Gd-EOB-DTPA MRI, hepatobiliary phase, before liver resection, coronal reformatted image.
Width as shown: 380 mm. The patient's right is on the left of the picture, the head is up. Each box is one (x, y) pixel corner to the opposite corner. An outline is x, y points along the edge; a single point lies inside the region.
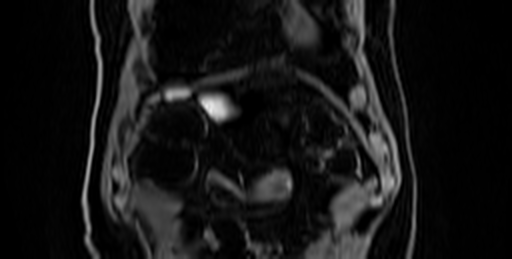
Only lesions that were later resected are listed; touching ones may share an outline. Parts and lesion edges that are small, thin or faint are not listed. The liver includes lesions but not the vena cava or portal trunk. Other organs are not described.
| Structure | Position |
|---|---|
| liver | (166, 89) to (187, 100) and (202, 97) to (235, 120) |
| liver lesion | (166, 93) to (187, 100); measuring 16 mm on this slice |